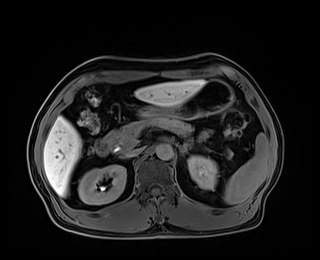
Gadoxetic acid (Gd-EOB-DTPA) enhanced liver MRI, hepatobiliary phase, axial slice.
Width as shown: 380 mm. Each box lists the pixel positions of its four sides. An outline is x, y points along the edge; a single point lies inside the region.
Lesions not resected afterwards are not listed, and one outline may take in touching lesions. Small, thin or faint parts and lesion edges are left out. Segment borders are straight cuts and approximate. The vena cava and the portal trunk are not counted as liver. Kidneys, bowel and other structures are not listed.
{"liver": "left=44, top=116, right=82, bottom=197 and left=134, top=78, right=206, bottom=106", "spleen": "outline (260, 134) (264, 136) (267, 148) (267, 166) (264, 175) (245, 199) (238, 202) (229, 202) (225, 199) (225, 189) (227, 188) (229, 180) (244, 165) (247, 164) (249, 160) (252, 159) (254, 153) (256, 152) (256, 139)", "right paraspinal muscle group (erector spinae)": "left=77, top=201, right=153, bottom=230", "left paraspinal muscle group (erector spinae)": "left=159, top=200, right=239, bottom=228"}